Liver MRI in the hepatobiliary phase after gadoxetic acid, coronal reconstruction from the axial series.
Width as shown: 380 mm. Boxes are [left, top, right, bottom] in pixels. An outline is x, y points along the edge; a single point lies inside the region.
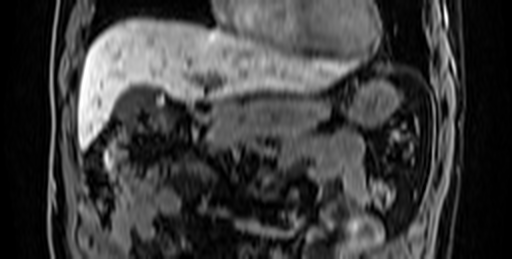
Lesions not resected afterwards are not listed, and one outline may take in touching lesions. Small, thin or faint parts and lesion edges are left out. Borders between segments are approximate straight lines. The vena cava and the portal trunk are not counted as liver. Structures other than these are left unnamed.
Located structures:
- Liver: outline 137,16 200,24 212,32 254,40 293,57 355,61 355,67 312,92 255,88 232,96 211,96 213,89 222,87 224,78 201,76 197,83 203,90 202,100 175,100 164,88 131,84 115,98 109,120 83,149 78,136 78,102 86,57 103,32